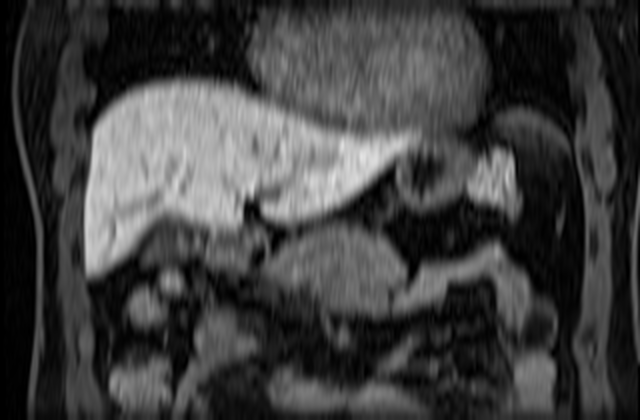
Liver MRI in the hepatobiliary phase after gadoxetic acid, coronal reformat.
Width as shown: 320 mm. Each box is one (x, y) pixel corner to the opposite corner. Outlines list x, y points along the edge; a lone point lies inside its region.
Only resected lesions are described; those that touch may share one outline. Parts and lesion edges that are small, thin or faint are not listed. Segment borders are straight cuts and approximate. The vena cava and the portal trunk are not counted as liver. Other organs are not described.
The liver lies at outline 189,77 193,84 228,84 287,119 304,119 327,133 416,133 417,145 393,153 372,181 318,216 299,216 296,223 265,216 262,204 276,203 280,194 273,181 243,197 240,223 153,216 114,265 87,272 84,211 94,127 129,91 186,84.